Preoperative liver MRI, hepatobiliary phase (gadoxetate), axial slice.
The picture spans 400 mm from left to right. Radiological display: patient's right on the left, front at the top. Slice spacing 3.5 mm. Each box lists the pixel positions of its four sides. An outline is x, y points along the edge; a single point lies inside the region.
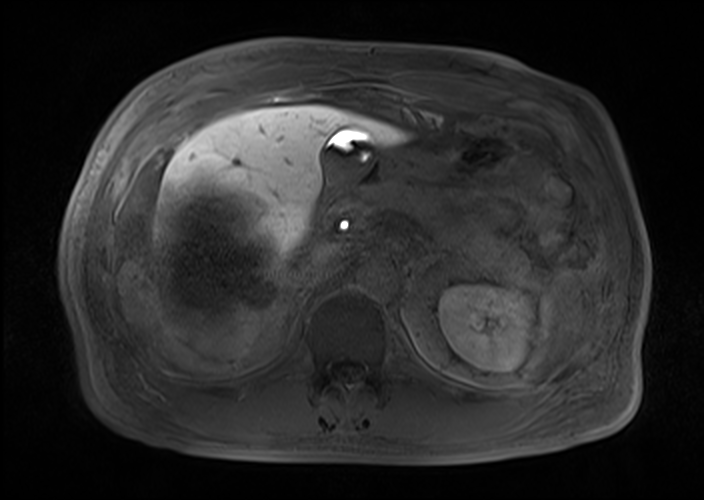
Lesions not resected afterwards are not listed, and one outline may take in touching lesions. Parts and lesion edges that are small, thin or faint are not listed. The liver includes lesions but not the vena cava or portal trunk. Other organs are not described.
{"liver": "outline (298, 104) (339, 104) (406, 132) (415, 132) (419, 137) (409, 143) (388, 145) (372, 139) (361, 127) (336, 127) (321, 146) (319, 197) (303, 241) (285, 262) (289, 297) (281, 317) (273, 324) (271, 335) (243, 357) (220, 359) (200, 353) (180, 343) (168, 331) (150, 281) (150, 228) (168, 164) (192, 134) (226, 116) (254, 108)", "right paraspinal musculature": "(282, 413)", "left paraspinal musculature": "outline (552, 384) (557, 387) (529, 417) (489, 441) (420, 443) (370, 437) (368, 424) (358, 425) (352, 417) (364, 402) (373, 402) (375, 409) (383, 412) (392, 388) (421, 388) (438, 404) (467, 406) (489, 404)", "hepatic lesion": "outline (202, 164) (231, 170) (248, 192) (265, 198) (269, 206) (267, 231) (275, 244) (271, 277) (279, 290) (279, 303) (271, 335) (227, 355) (200, 353) (180, 343) (164, 323) (150, 281) (150, 228) (162, 203) (162, 192) (168, 182); measuring 110 mm on this slice; hypointense to the surrounding liver"}